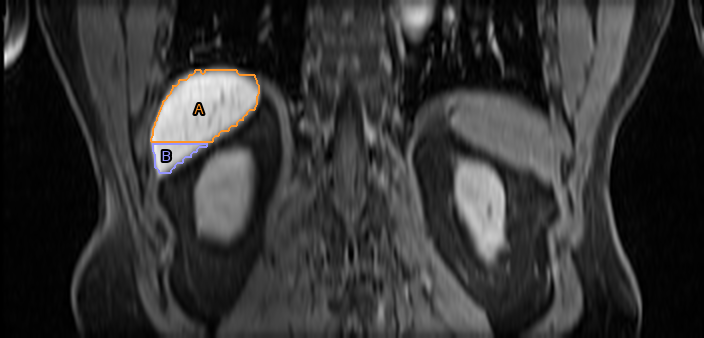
Preoperative liver MRI, hepatobiliary phase (gadoxetate), coronal reformatted image, with regions outlined and lettered.
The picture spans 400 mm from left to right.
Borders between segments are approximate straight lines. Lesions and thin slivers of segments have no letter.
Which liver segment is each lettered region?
A: segment VII (right posterior section, superior)
B: segment VI (right posterior section, inferior)